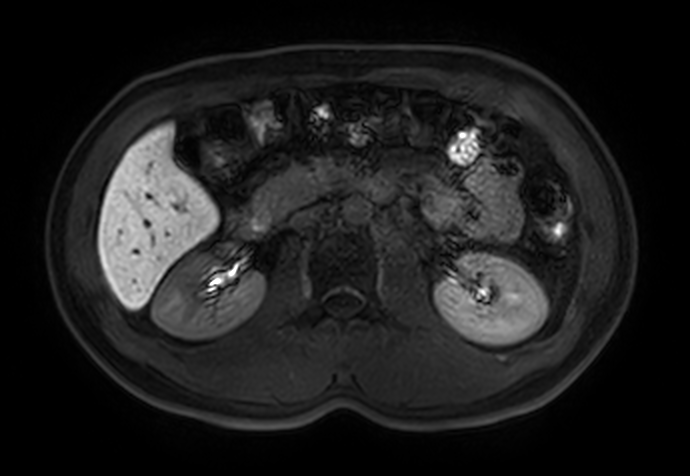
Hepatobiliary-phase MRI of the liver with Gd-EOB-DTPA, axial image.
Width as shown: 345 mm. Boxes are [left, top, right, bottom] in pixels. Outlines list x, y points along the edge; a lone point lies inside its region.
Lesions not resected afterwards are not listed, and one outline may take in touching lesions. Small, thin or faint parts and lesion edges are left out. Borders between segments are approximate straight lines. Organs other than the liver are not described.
Couinaud segment V: outline 162,126 173,128 173,163 211,200 217,214 213,227 203,237 100,231 104,198 114,172 138,140. Couinaud segment VI occupies outline 100,232 201,239 169,264 143,305 128,307 106,277 98,247.
No lesion that was later resected is cut by this slice.